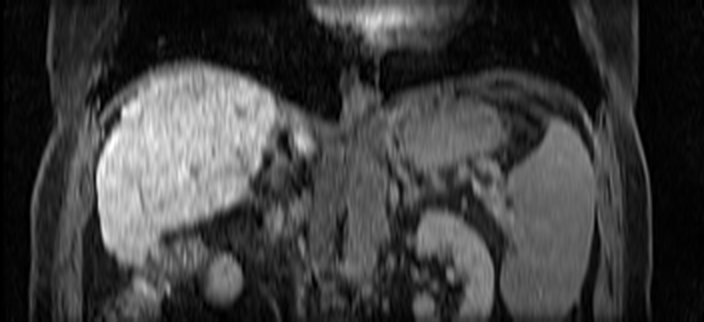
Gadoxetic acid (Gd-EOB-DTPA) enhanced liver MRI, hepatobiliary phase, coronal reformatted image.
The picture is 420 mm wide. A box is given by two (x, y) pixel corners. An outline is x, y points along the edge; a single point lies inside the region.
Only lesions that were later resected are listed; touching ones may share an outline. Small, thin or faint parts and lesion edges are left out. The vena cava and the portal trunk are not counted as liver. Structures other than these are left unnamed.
The liver lies at box (96, 65)-(273, 256) and point (304, 135). The spleen lies at (504, 116)-(593, 321).
This slice passes through no resected lesion.